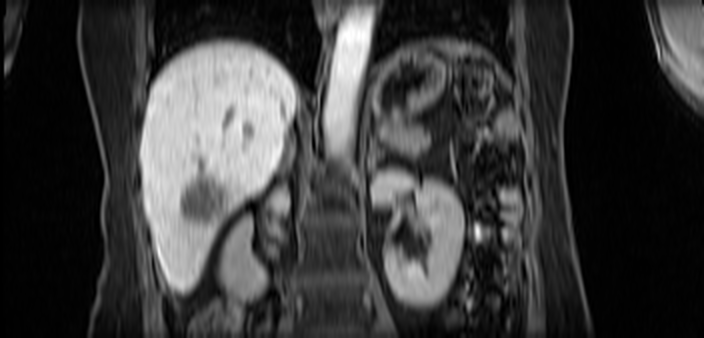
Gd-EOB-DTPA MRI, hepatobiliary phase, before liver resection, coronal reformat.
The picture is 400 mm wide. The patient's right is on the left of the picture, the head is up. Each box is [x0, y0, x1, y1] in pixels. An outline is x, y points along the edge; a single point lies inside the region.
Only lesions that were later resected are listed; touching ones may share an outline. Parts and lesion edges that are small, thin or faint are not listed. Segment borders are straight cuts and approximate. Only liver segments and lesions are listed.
Segment VI: (192, 182). Segment VII is seen at (217, 86).